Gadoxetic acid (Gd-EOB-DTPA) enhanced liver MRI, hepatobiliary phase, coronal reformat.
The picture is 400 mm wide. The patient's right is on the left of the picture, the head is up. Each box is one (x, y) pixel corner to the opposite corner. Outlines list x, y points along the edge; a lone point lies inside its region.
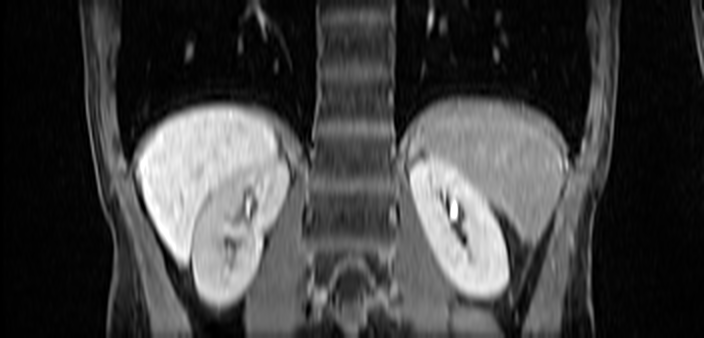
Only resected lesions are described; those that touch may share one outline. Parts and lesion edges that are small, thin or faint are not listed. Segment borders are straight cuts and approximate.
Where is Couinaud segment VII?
(152, 106) to (275, 142).
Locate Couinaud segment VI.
Outline 151,142 276,142 279,146 275,162 266,168 237,168 205,191 191,233 189,262 179,263 152,220 140,183 138,159 144,157 146,143.
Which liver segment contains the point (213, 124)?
Couinaud segment VII.
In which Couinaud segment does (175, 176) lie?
Couinaud segment VI.
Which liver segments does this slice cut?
Couinaud segments VI and VII.